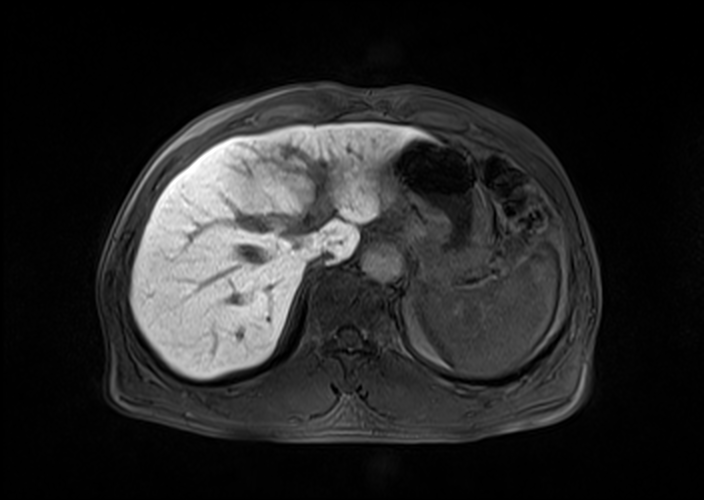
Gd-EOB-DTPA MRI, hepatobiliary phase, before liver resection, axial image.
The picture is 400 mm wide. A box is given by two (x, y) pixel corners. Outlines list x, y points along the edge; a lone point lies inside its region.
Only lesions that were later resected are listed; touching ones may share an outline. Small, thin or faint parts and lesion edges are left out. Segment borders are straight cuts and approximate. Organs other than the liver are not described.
S1 is seen at outline (332, 218) (355, 224) (359, 232) (359, 239) (351, 255) (345, 259) (338, 259) (330, 253) (329, 249) (322, 249) (315, 257) (308, 257) (304, 251) (306, 234) (317, 232). S3 occupies outline (348, 122) (417, 126) (427, 132) (427, 139) (410, 141) (397, 153) (373, 166) (371, 179) (377, 196) (377, 215) (367, 223) (352, 223) (336, 209) (332, 162) (325, 157) (308, 155) (298, 143) (296, 124). S4 lies at outline (292, 124) (295, 124) (299, 145) (280, 145) (279, 165) (284, 172) (301, 172) (304, 178) (313, 182) (313, 201) (306, 203) (303, 211) (258, 211) (198, 159) (206, 150) (232, 136) (279, 130). S7 is seen at outline (138, 248) (305, 260) (289, 307) (285, 308) (277, 339) (267, 357) (253, 365) (224, 369) (209, 377) (186, 375) (164, 359) (144, 335) (130, 307) (130, 276). S8 lies at outline (196, 158) (257, 210) (245, 220) (250, 228) (283, 234) (292, 244) (303, 246) (307, 257) (282, 259) (138, 247) (160, 192).
This slice passes through no resected lesion.